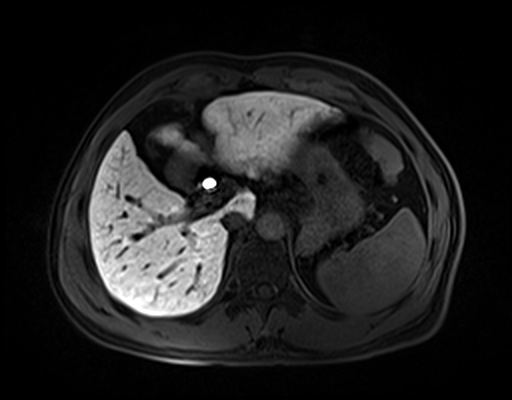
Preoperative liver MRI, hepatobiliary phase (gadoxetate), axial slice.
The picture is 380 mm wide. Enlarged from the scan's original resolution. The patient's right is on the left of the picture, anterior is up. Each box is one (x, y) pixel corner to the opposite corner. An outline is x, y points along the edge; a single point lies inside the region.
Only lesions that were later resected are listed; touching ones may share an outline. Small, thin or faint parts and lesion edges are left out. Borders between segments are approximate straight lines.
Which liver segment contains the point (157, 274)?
Segment 6.
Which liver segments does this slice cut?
Segments 1, 3, 4, 5 and 6.
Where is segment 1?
Outline 244,190 249,190 255,196 255,209 251,217 246,217 235,211 220,213 220,210 238,192.
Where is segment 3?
Outline 246,92 283,92 313,98 329,106 333,115 320,117 304,127 281,167 248,175 218,159 216,132 204,119 204,110 214,100.